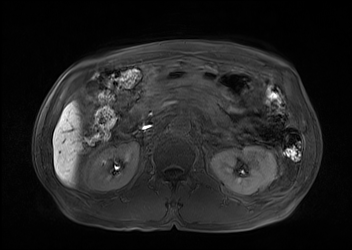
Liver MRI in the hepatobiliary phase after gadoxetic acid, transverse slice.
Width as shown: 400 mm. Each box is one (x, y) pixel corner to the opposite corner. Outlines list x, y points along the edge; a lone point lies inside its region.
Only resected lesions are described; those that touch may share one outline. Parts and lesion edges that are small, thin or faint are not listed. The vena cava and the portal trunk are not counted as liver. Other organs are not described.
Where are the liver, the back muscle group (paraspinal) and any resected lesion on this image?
The liver lies at (53, 100) to (79, 185). The right back muscle group (paraspinal) is seen at (145, 204). The left back muscle group (paraspinal) lies at (178, 186) to (248, 223).